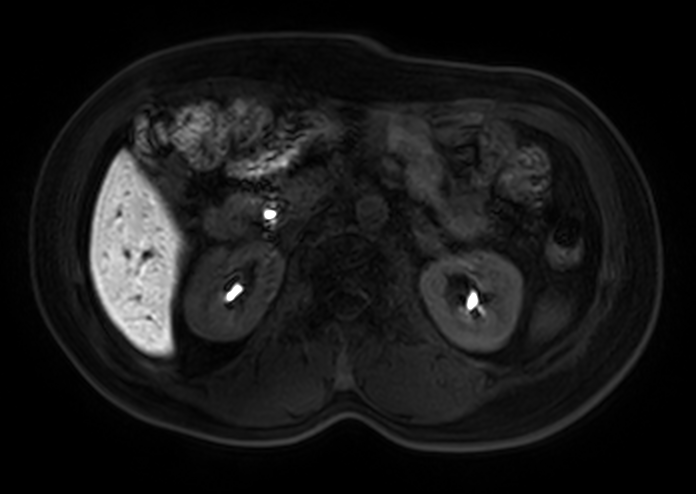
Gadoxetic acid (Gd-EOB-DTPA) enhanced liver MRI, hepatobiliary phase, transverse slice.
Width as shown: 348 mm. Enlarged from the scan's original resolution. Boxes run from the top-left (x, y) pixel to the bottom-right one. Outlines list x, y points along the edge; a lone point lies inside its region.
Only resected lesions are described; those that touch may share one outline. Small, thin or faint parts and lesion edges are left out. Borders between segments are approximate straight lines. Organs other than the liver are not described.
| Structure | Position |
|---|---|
| segment V (right anterior section, inferior) | (133, 233) |
| segment VI (right posterior section, inferior) | (142, 309) |
This slice passes through no resected lesion.